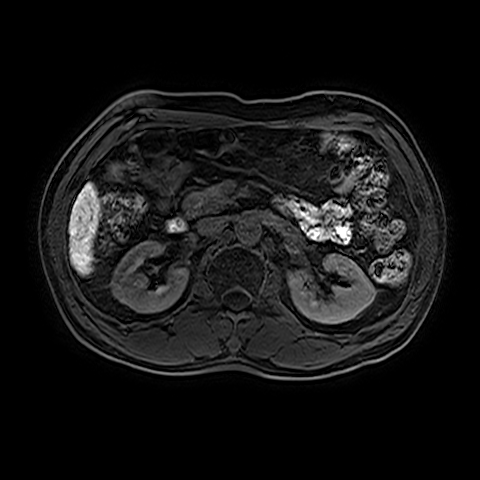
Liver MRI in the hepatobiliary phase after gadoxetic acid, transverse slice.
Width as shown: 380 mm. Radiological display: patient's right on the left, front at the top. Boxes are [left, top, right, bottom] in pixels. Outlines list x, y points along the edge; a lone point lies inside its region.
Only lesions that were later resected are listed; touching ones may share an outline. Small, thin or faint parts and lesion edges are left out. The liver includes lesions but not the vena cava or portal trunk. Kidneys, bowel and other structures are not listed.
{"liver": "outline 87,184 90,184 95,192 98,210 97,222 90,239 91,269 83,274 76,269 71,259 69,227 73,206", "right paraspinal musculature": "outline 195,311 206,311 213,318 222,317 232,323 228,335 225,338 218,338 219,347 214,353 200,353 190,358 175,359 155,357 132,346 131,341 137,335 165,329 183,313", "left paraspinal musculature": "outline 264,315 287,319 309,339 322,338 337,344 342,349 341,355 331,361 305,366 284,364 263,356 253,356 248,349 251,340 241,338 239,324"}